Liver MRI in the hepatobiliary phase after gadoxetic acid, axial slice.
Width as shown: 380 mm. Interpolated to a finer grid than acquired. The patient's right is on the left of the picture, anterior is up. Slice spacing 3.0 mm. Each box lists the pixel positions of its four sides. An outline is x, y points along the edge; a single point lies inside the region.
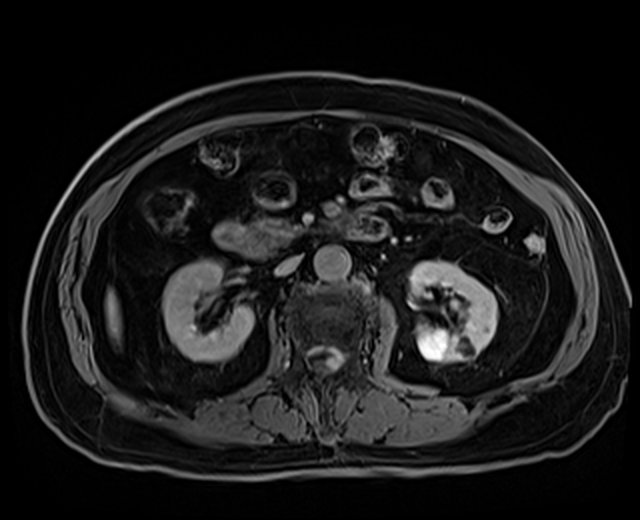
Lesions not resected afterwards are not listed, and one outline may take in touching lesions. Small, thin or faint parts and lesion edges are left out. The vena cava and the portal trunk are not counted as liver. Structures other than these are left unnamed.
On this slice:
- Liver: left=106, top=288, right=121, bottom=337
- Right paraspinal musculature: left=188, top=394, right=317, bottom=445
- Left paraspinal musculature: left=334, top=390, right=467, bottom=447
This slice passes through no resected lesion.